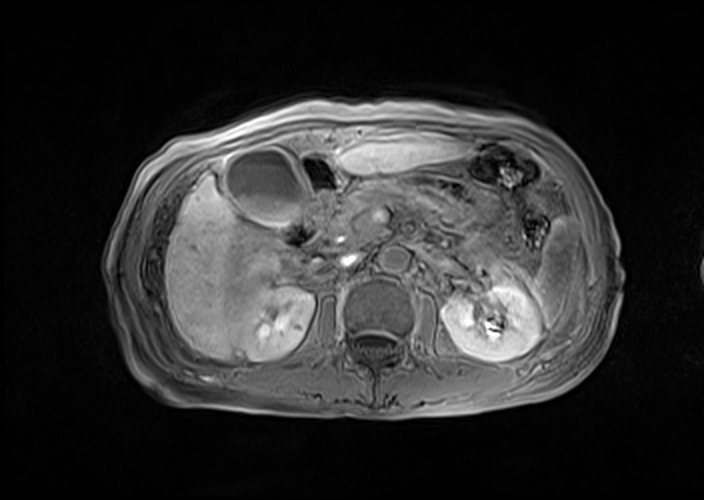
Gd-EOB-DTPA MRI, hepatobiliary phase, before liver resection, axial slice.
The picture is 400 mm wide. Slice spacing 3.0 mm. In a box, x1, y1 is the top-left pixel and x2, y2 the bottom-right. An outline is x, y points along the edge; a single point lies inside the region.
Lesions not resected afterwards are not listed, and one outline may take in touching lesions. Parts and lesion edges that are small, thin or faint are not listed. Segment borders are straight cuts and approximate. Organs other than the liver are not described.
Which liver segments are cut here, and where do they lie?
Segment 3: (390, 156). Segment 5 occupies x1=166 y1=174 x2=279 y2=301. Segment 6 lies at outline 240,286 235,312 235,355 229,359 216,359 194,349 174,325 170,302.